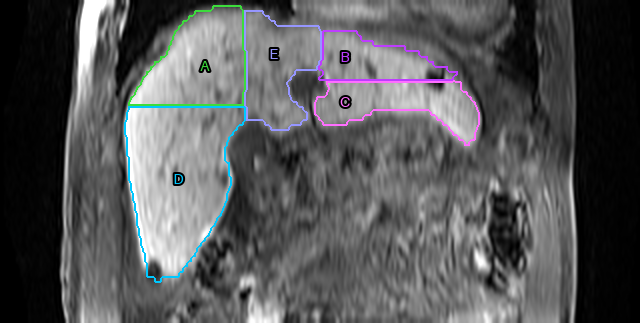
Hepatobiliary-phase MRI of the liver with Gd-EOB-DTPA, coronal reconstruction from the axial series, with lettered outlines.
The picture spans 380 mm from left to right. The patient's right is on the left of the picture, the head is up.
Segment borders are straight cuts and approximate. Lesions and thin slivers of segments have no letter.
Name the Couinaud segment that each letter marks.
A: segment VIII
B: segment II
C: segment III
D: segment V
E: segment IV